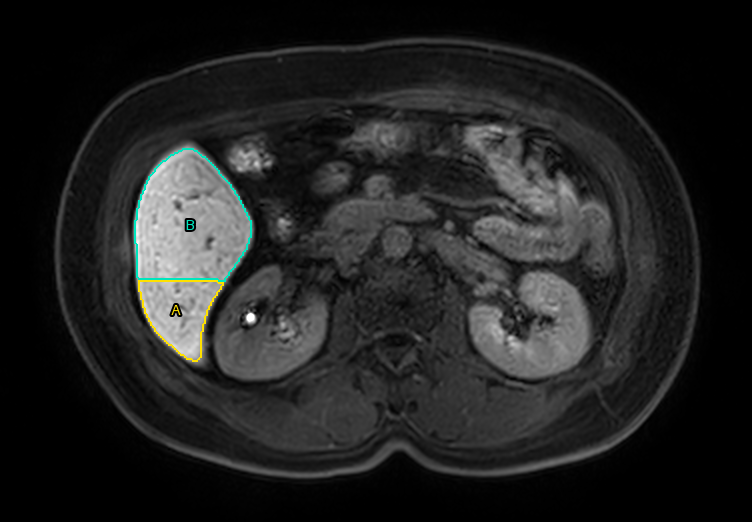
Liver MRI in the hepatobiliary phase after gadoxetic acid, axial slice, with regions outlined and lettered.
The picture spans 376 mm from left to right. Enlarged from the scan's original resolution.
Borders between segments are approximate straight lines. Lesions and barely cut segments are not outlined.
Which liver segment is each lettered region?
A: segment VI
B: segment V